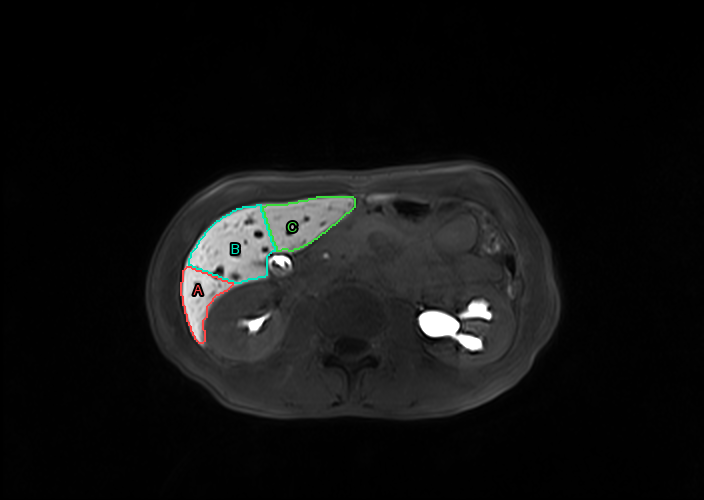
Preoperative liver MRI, hepatobiliary phase (gadoxetate), axial slice, with regions outlined and lettered.
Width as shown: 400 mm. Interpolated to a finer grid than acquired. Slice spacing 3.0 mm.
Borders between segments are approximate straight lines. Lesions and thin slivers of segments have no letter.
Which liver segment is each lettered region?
A: segment VI
B: segment V
C: segment IV